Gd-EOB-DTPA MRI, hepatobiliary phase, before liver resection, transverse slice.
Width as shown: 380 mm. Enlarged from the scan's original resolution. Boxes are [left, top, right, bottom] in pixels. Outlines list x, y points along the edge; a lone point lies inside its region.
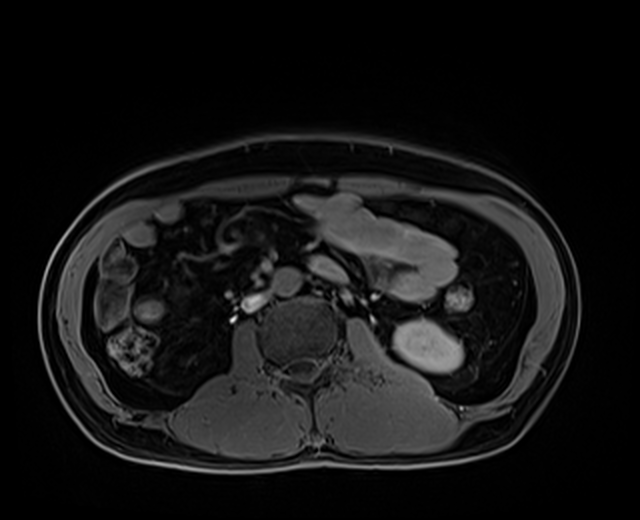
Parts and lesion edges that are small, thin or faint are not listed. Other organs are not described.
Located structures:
- Right paraspinal muscle group: [174, 394, 305, 455]
- Left paraspinal muscle group: [318, 382, 455, 451]